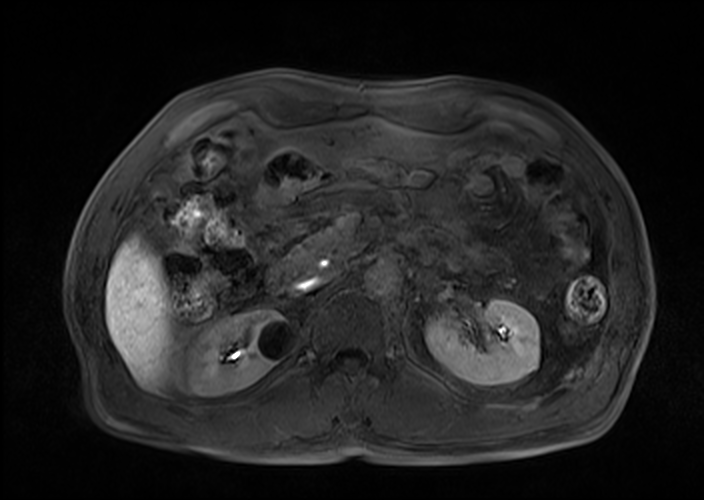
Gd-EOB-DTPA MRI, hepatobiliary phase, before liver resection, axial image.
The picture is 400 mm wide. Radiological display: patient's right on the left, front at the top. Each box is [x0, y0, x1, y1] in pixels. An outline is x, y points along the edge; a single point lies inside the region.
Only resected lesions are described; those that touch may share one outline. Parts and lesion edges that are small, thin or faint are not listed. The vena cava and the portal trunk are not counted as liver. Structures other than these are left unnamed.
The liver occupies [108, 246, 167, 387]. Right paraspinal muscle group (erector spinae): (292, 412). The left paraspinal muscle group (erector spinae) lies at (410, 411).